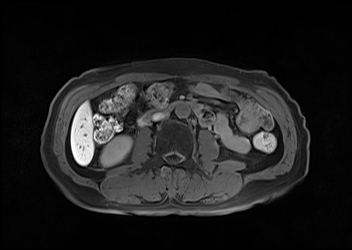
Preoperative liver MRI, hepatobiliary phase (gadoxetate), transverse slice.
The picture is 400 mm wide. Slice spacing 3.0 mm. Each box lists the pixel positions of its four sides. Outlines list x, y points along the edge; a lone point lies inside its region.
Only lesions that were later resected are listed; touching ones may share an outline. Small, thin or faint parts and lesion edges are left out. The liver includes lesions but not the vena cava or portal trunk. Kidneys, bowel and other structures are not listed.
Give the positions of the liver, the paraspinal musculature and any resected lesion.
The liver lies at left=71, top=100, right=94, bottom=165. The right paraspinal musculature occupies left=101, top=173, right=164, bottom=202. Left paraspinal musculature: left=175, top=173, right=239, bottom=203.